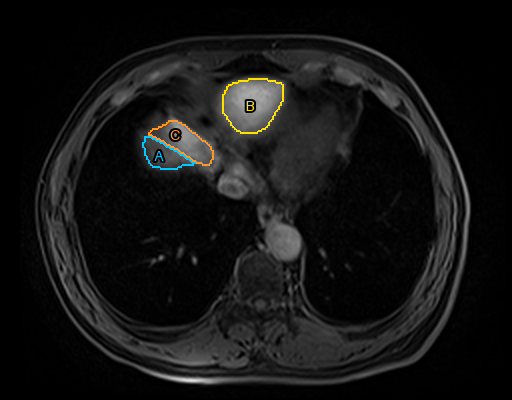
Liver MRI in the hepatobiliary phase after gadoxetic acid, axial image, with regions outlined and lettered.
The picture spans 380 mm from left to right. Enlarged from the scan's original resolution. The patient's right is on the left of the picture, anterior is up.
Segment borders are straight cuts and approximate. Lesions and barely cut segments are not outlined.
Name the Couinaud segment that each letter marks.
A: segment VIII
B: segment II
C: segment IV